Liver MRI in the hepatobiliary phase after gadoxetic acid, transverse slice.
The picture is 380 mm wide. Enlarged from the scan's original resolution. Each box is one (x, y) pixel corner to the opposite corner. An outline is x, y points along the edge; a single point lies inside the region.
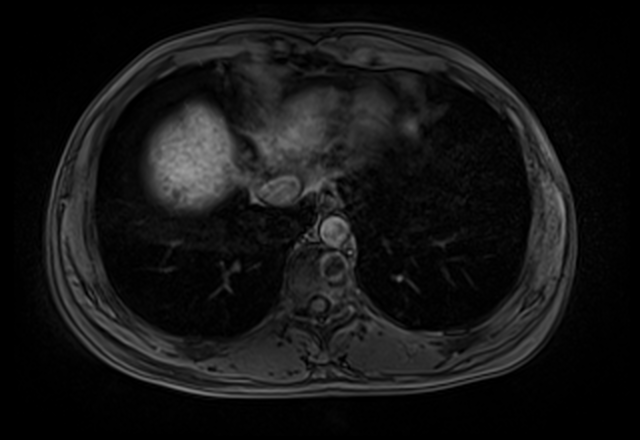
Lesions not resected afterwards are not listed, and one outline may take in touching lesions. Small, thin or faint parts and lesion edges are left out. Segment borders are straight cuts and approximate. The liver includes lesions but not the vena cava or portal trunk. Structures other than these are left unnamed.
{"liver": "outline 192,106 205,108 221,118 233,146 237,175 219,195 203,205 176,205 152,183 150,146 164,124"}